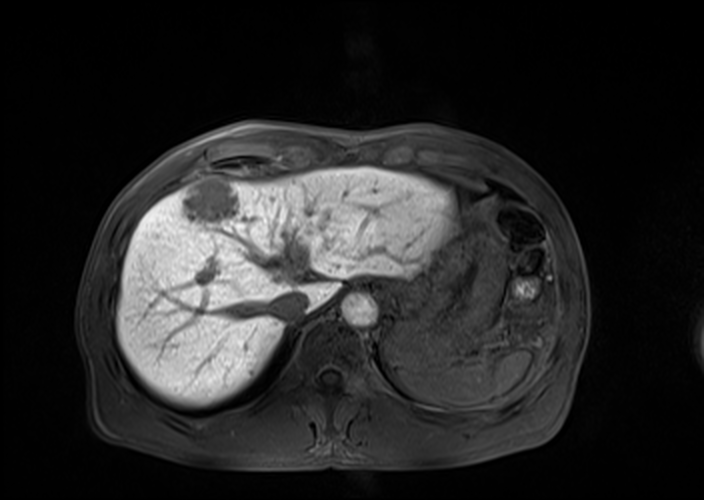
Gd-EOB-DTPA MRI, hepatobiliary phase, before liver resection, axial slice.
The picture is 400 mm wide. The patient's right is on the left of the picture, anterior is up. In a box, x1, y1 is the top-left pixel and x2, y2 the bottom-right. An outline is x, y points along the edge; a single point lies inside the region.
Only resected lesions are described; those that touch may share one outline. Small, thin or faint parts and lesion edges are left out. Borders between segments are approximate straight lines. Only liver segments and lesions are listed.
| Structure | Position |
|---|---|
| segment I | outline 316,280 337,280 341,285 325,303 322,303 317,309 306,313 306,310 308,309 308,298 301,291 294,288 300,284 305,284 306,282 315,282 |
| segment II | x1=296 y1=168 x2=449 y2=279 |
| segment IV | outline 204,178 229,178 250,184 295,178 301,241 293,235 286,237 277,253 260,257 190,189 192,184 |
| segment VII | x1=118 y1=306 x2=281 y2=403 |
| segment VIII | outline 188,186 259,256 257,265 287,286 287,291 269,300 269,307 144,309 120,305 124,260 140,220 160,200 |
| hepatic lesion | x1=182 y1=178 x2=239 y2=221; located in segment IV, extending into segment VIII; 34 mm across on this slice; darker than the surrounding parenchyma |